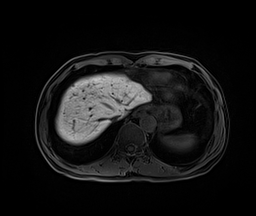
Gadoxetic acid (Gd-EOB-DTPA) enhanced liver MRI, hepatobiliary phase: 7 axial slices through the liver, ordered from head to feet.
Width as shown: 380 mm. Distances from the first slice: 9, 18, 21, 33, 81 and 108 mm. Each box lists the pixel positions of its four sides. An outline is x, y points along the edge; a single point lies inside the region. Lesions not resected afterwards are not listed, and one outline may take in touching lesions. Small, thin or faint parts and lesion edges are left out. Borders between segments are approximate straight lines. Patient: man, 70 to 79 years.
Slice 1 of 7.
Cuts segments I, II, IV, VII and VIII.
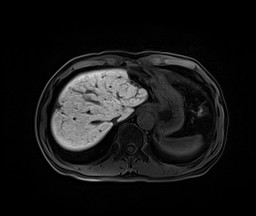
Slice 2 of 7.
Cuts segments I, II, IV, VII and VIII. Hepatic lesion 1 at left=56, top=102, right=62, bottom=110, lying in segment VIII, longest diameter 12 mm here, hypointense relative to the liver. Hepatic lesion 2 at left=84, top=95, right=90, bottom=101, lying in segment VIII, partly also segment IV, measuring 11 mm on this slice, hypointense to the surrounding liver.
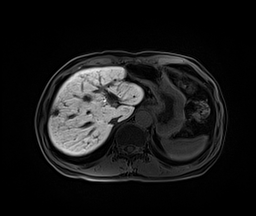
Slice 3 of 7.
Cuts segments I, III, IV, VII and VIII. Hepatic lesion 1 at left=51, top=108, right=59, bottom=117, located in segment VIII, measuring 16 mm on this slice, darker than the surrounding parenchyma. Hepatic lesion 2 at left=83, top=93, right=92, bottom=102, in segments IV and VIII, longest diameter 16 mm here, darker than the surrounding parenchyma.
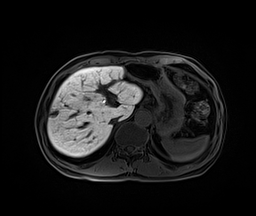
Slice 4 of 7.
Cuts segments I, III, IV, VII and VIII. Hepatic lesion 1 at left=49, top=108, right=59, bottom=118, lying in segment VIII, measuring 19 mm on this slice, hypointense relative to the liver. Hepatic lesion 2 at left=83, top=95, right=90, bottom=100, lying in segment VIII, extending into segment IV, longest diameter 12 mm here, hypointense relative to the liver.
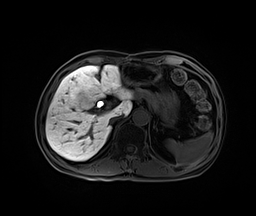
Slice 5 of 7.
Cuts segments I, III, IV, V and VI.
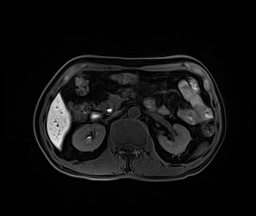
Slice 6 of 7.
Cuts the liver.
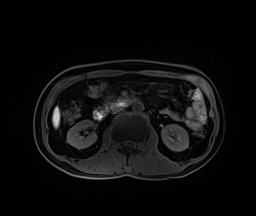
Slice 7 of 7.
Cuts the liver.
Overall: hepatic lesion 1 in segment VIII, up to 20 mm across; hepatic lesion 2 in segments IV and VIII, up to 16 mm across; later resected. Histology of the resected specimen: hepatic metastasis. Non-tumoral liver on pathology: hepatitis.